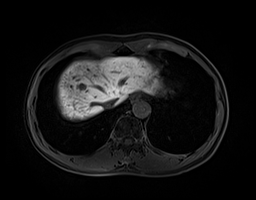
Gadoxetic acid (Gd-EOB-DTPA) enhanced liver MRI, hepatobiliary phase, transverse slice.
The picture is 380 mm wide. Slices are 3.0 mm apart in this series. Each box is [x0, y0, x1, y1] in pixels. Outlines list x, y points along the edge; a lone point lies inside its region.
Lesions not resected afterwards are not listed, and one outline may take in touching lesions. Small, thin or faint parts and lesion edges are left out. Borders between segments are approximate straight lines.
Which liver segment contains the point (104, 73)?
Couinaud segment IV.
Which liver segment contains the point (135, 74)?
Couinaud segment II.
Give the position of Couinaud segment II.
Outline 117,57 134,57 147,62 157,73 158,79 160,81 160,88 154,93 149,93 142,89 136,89 127,94 120,93 121,79 114,60 114,58.
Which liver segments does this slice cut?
Couinaud segments I, II, IV, VII and VIII.
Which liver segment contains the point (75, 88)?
Couinaud segment VIII.
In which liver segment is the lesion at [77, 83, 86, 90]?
Couinaud segment VIII.
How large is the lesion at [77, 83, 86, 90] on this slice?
About 15 mm.